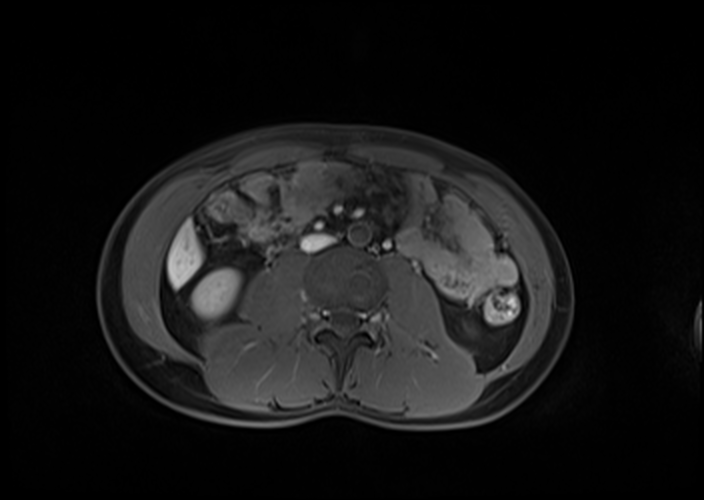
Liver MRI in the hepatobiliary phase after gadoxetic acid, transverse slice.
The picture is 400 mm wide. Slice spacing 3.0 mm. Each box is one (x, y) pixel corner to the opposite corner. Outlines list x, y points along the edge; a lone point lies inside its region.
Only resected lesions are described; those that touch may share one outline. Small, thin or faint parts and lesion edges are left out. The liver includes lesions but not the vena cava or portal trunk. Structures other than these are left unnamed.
The liver lies at (168, 216) to (205, 289). The right paraspinal muscle group lies at (208, 330) to (333, 407). Left paraspinal muscle group: (348, 344) to (471, 411).